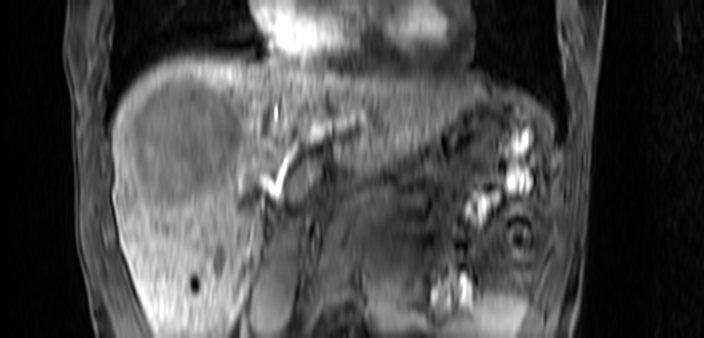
Liver MRI in the hepatobiliary phase after gadoxetic acid, coronal reconstruction from the axial series.
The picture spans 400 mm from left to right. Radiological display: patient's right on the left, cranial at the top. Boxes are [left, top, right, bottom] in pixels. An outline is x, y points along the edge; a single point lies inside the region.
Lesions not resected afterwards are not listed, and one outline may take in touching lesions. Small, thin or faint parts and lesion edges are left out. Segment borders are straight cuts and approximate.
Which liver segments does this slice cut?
Segments 2, 3, 4, 5, 6, 7 and 8.
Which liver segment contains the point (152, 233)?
Segment 6.
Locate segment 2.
Outline 289,79 485,85 489,98 486,105 459,105 462,115 441,120 431,133 431,141 418,142 416,147 323,147 330,125 322,114 326,107 318,104 320,96 314,89 291,89.
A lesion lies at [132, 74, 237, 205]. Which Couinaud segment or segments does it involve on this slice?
Segment 7.
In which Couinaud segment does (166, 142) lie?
Segment 7.
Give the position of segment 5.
Outline 203,200 263,201 281,209 263,223 255,278 243,286 247,294 229,337 154,337 138,291 152,289 146,283 154,278 151,269 198,257 182,249 198,246 190,239 202,236.